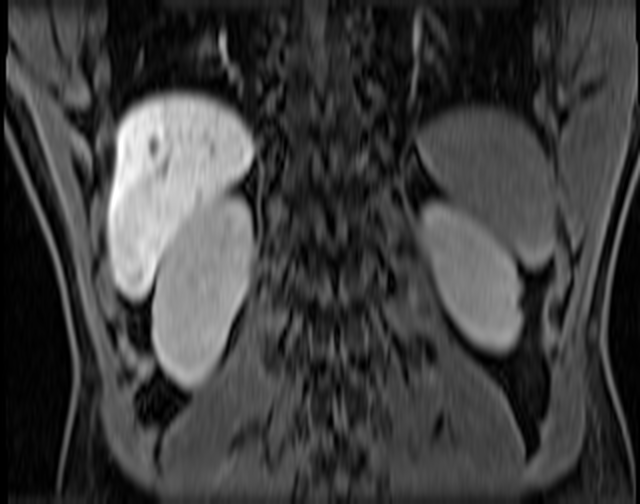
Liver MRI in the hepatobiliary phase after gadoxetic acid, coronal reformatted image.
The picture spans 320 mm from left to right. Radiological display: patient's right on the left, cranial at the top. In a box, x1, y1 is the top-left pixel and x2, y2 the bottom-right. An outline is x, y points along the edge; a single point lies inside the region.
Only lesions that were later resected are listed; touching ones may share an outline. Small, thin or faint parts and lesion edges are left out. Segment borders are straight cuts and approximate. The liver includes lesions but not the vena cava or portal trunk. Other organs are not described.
Located structures:
- Liver: x1=108 y1=91 x2=251 y2=293
- Spleen: x1=420 y1=112 x2=555 y2=265
- Focal liver lesion: x1=146 y1=133 x2=161 y2=160; located in Couinaud segment VII; measuring 15 mm on this slice